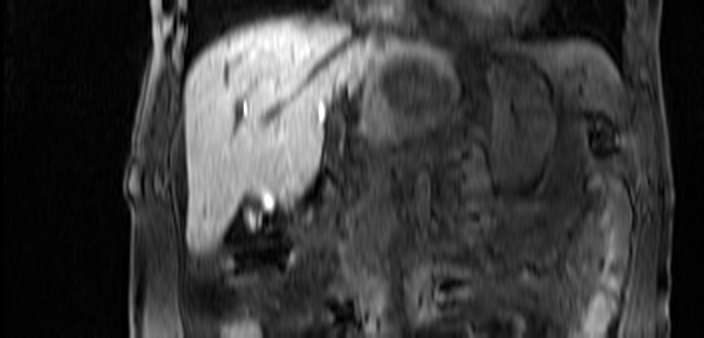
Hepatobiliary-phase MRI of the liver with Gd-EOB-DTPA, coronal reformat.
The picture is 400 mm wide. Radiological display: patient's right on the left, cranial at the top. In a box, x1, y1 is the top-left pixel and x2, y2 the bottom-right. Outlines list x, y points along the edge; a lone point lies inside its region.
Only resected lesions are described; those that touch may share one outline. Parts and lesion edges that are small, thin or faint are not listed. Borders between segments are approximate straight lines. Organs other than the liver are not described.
{"Couinaud segment II": "x1=360 y1=37 x2=459 y2=116", "Couinaud segment III": "x1=356 y1=116 x2=453 y2=136", "Couinaud segment IV": "outline 325,21 348,26 353,37 361,37 359,83 354,94 323,101 323,109 317,112 325,133 319,172 296,205 281,205 296,188 294,175 304,157 304,127 314,98 316,54", "Couinaud segment V": "x1=186 y1=127 x2=303 y2=252", "Couinaud segment VIII": "x1=184 y1=16 x2=323 y2=126", "liver lesion": "x1=374 y1=53 x2=459 y2=120; lying in Couinaud segment II; measuring 51 mm on this slice; hypointense to the surrounding liver"}